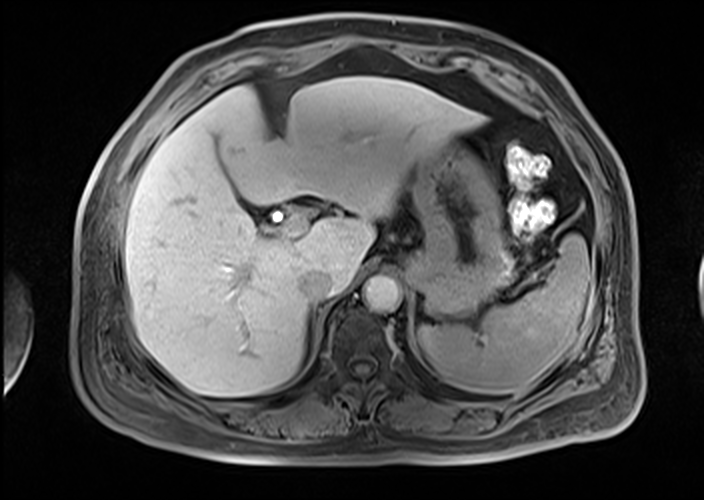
Liver MRI in the hepatobiliary phase after gadoxetic acid, axial slice.
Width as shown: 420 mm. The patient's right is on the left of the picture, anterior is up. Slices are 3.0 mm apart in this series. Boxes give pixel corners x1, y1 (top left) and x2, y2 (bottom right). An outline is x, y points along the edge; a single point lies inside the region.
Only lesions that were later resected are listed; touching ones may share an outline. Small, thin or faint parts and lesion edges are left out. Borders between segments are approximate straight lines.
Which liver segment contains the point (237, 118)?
Couinaud segment IV.
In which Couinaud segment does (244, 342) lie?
Couinaud segment VI.
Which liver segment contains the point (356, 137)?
Couinaud segment III.
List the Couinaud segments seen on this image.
Couinaud segments I, III, IV, V and VI.
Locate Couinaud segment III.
Outline 342,76 379,76 413,82 464,108 477,110 489,118 489,123 480,123 469,131 444,137 425,159 403,176 389,213 362,217 329,197 304,193 298,158 288,141 292,96 304,86.